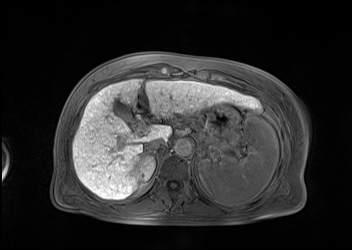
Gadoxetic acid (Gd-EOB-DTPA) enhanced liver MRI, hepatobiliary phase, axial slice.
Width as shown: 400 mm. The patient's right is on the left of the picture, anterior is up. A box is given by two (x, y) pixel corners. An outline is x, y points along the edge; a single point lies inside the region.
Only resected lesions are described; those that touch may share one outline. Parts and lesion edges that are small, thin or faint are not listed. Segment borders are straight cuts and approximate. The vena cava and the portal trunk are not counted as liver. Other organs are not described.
The liver is seen at outline (135, 79) (142, 80) (137, 103) (127, 105) (118, 100) (111, 107) (112, 113) (127, 124) (135, 139) (142, 139) (147, 130) (155, 124) (165, 124) (172, 132) (167, 140) (160, 137) (142, 142) (142, 150) (134, 159) (130, 170) (136, 182) (135, 189) (124, 198) (109, 199) (97, 194) (79, 179) (73, 162) (73, 142) (89, 101) (109, 86) and outline (150, 79) (194, 81) (220, 86) (244, 95) (253, 96) (259, 101) (260, 107) (259, 109) (249, 109) (239, 104) (220, 101) (216, 104) (209, 105) (193, 112) (178, 112) (170, 117) (165, 117) (154, 113) (150, 108) (145, 90) (145, 83). The spleen is seen at outline (251, 115) (260, 117) (272, 127) (276, 135) (278, 156) (275, 165) (264, 187) (251, 197) (238, 202) (221, 201) (212, 194) (198, 164) (207, 160) (221, 165) (229, 156) (239, 163) (246, 157) (253, 144) (252, 135) (247, 128).